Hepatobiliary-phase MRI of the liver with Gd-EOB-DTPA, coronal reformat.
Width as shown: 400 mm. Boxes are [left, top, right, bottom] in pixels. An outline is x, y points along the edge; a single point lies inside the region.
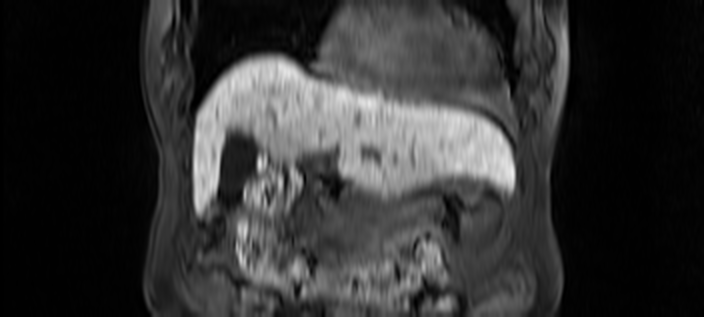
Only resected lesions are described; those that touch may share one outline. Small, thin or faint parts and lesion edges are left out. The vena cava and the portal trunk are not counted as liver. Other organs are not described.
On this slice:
- Liver: outline 257,53 292,58 309,79 326,79 347,90 404,100 407,106 460,106 486,116 509,144 515,170 511,194 500,194 488,179 463,179 460,173 423,179 405,194 370,194 342,178 338,147 307,157 272,157 250,136 227,136 217,194 197,216 198,107 217,79
No resected lesion lies on this slice.